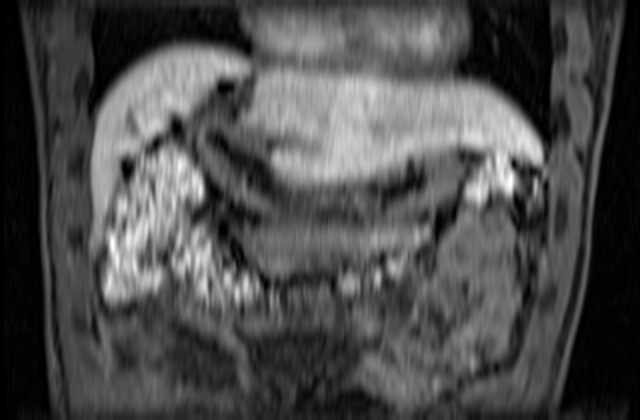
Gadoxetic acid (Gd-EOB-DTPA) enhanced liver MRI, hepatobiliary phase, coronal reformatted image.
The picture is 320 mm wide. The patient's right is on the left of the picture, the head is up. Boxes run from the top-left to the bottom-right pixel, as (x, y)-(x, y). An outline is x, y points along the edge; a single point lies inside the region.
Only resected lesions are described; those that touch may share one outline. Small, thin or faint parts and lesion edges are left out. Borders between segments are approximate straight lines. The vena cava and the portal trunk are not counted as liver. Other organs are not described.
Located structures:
- Liver: outline (159, 49) (228, 49) (251, 70) (484, 84) (513, 106) (541, 159) (510, 146) (441, 146) (352, 181) (289, 181) (274, 166) (280, 134) (244, 124) (252, 78) (217, 76) (188, 111) (121, 155) (97, 216) (98, 113) (120, 78)
- Hepatic lesion: (122, 105)-(141, 139); in segment VIII; longest diameter 18 mm here; hypointense relative to the liver